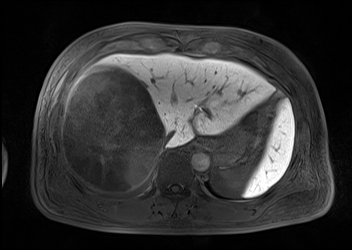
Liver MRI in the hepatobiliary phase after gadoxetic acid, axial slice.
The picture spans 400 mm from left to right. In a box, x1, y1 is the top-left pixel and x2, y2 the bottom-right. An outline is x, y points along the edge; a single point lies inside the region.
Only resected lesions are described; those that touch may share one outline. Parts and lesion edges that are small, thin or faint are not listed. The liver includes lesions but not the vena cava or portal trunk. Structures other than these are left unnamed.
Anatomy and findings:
- Liver: box x1=61 y1=53 x2=275 y2=194 and outline 288,97 291,104 294,121 293,146 288,166 282,176 263,193 253,197 244,197 241,195 245,191 245,188 250,177 255,171 257,164 262,159 265,146 271,134 276,114 275,107 277,103
- Spleen: x1=216 y1=165 x2=249 y2=191
- Liver lesion: x1=62 y1=64 x2=166 y2=194; 152 mm across on this slice; hypointense relative to the liver